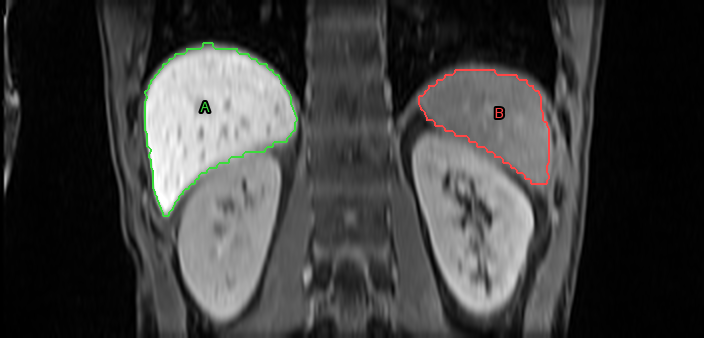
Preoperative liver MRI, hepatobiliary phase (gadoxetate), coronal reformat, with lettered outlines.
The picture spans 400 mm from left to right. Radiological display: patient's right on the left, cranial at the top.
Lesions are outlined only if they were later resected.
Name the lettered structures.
A: liver
B: spleen